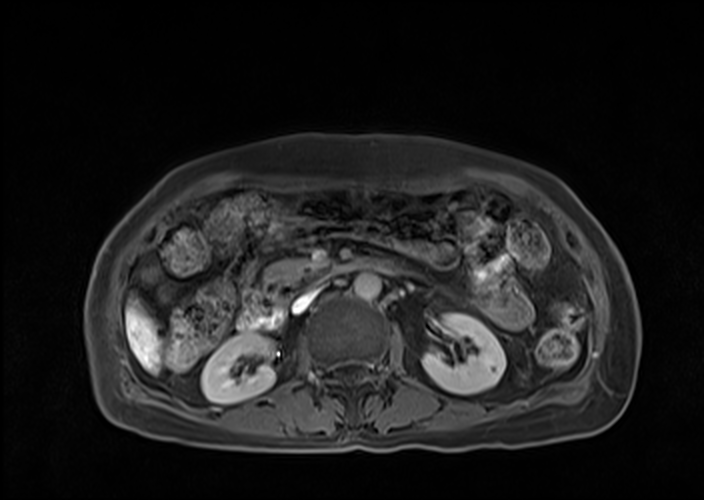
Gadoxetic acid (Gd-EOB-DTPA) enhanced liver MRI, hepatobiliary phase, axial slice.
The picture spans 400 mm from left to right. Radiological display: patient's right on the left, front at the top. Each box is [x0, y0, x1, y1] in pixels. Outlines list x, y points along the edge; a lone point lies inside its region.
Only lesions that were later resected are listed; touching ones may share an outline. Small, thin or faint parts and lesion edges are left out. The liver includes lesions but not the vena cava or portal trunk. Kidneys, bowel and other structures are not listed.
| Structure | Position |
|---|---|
| liver | outline 128,300 141,308 141,311 147,314 153,322 157,351 159,352 159,375 150,375 144,369 128,343 128,332 126,331 126,304 |
| right back muscle group (paraspinal) | outline 298,392 307,394 316,408 319,408 322,400 326,398 343,404 343,421 337,424 333,433 254,433 234,429 222,421 222,416 230,410 267,408 274,402 |
| left back muscle group (paraspinal) | outline 400,390 437,402 440,412 452,404 477,404 483,413 447,429 430,429 426,422 432,418 418,417 401,427 380,431 366,417 366,402 379,396 389,406 |
No lesion that was later resected is cut by this slice.